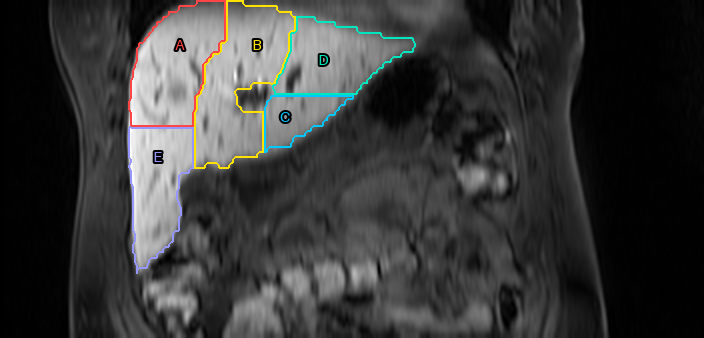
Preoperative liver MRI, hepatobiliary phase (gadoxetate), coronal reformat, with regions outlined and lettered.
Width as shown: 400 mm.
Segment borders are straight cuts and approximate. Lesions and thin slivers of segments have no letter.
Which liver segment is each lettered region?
A: segment VIII
B: segment IV
C: segment III
D: segment II
E: segment V